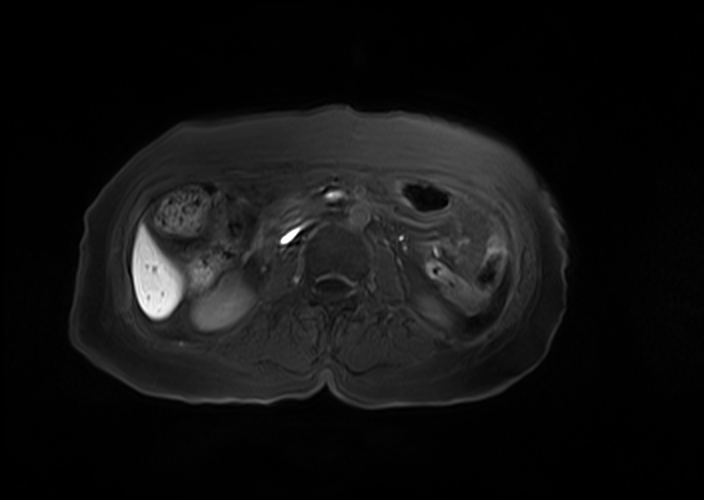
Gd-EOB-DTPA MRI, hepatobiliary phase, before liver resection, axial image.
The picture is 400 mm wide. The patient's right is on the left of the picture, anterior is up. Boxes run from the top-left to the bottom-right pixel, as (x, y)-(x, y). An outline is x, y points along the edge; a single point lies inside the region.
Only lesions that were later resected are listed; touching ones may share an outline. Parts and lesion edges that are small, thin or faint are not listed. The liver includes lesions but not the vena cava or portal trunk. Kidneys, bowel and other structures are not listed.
On this slice:
- Liver: (132, 224)-(181, 319)
- Right back muscle group (paraspinal): (258, 344)
- Left back muscle group (paraspinal): (363, 350)
No lesion that was later resected is cut by this slice.